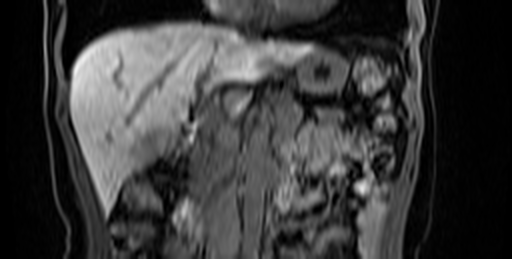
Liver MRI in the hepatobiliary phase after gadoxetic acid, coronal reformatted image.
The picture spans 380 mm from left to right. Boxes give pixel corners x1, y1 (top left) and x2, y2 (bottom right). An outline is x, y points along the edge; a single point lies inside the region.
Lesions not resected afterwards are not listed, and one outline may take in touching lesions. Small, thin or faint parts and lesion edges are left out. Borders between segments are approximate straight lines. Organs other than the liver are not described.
Segment II: outline 221,28 226,28 228,32 236,32 249,45 260,45 263,40 296,40 299,45 311,45 311,51 300,60 292,60 290,64 279,64 277,60 262,60 257,68 212,68 218,32. Segment III: outline 210,69 261,69 261,75 256,80 227,80 224,84 213,84 207,88. Segment IV occupies outline 187,24 202,24 204,28 216,28 217,43 211,68 209,72 199,74 187,102 187,112 183,120 172,124 168,108 170,78 184,51. Segment V occupies outline 72,109 169,110 169,128 153,128 150,133 145,134 137,150 137,164 125,175 111,209 104,209 102,205 102,199 74,128. Segment VIII: outline 147,24 185,25 183,51 169,78 167,108 72,108 72,74 80,53 93,40 99,40 107,32 115,32 117,28 145,28.